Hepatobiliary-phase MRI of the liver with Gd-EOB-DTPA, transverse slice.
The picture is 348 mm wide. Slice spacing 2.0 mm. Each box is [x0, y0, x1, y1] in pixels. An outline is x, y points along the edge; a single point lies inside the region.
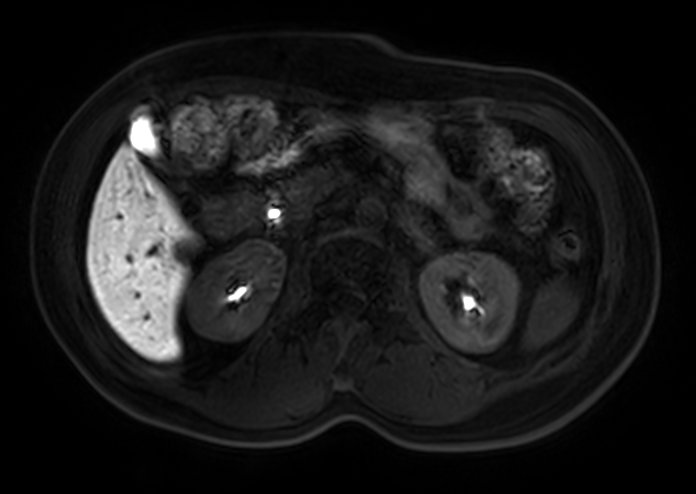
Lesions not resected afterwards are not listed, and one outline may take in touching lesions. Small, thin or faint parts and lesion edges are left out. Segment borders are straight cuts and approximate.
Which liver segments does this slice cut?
Segments V and VI.
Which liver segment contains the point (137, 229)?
Segment V (right anterior section, inferior).